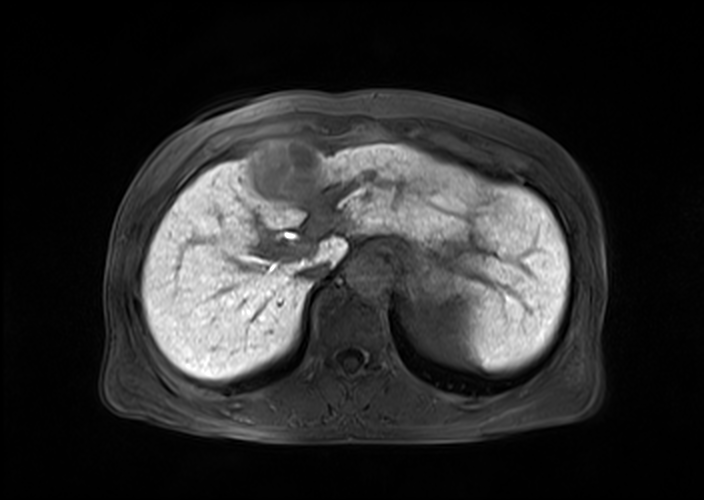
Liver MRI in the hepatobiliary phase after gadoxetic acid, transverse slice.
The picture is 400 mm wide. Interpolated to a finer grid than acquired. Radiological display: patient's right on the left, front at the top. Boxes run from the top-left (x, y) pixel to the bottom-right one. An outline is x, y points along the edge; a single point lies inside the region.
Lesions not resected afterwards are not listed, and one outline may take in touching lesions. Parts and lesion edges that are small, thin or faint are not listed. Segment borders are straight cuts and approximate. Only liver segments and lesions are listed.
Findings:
- Couinaud segment I: outline 330,236 341,236 347,242 345,255 335,265 332,265 329,261 322,261 316,263 313,267 304,267 299,271 292,271 292,260 315,256 318,251 318,244
- Couinaud segment III: outline 376,144 409,148 490,184 521,186 551,212 567,250 569,279 555,331 531,363 498,371 470,359 470,304 454,285 452,262 407,235 362,235 356,229 336,179 336,154
- Couinaud segment IV: outline 276,138 303,142 324,158 335,156 335,179 326,183 317,195 311,199 306,197 299,204 305,215 297,225 290,223 222,165 245,160 246,152
- Couinaud segment V: outline 220,164 293,224 293,227 274,231 259,244 260,258 269,258 270,262 291,260 291,267 146,275 152,244 162,222 178,198
- Couinaud segment VI: (144, 268) to (311, 377)
- Focal liver lesion: (246, 142) to (325, 209); lying in Couinaud segment IV; 48 mm across on this slice; hypointense to the surrounding liver